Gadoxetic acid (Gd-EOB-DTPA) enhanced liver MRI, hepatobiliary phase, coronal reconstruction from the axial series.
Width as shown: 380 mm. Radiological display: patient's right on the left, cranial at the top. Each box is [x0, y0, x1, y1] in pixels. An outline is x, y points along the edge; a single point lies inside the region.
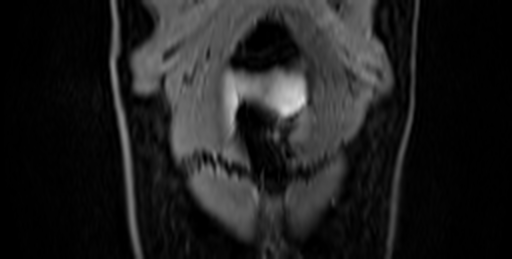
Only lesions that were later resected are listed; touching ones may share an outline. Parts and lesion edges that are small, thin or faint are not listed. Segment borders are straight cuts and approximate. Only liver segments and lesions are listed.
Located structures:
- Segment III: outline 271,73 301,74 305,95 293,112 276,112 274,108 268,108 254,96 240,92 238,81 241,77 268,77
- Segment IV: outline 229,73 232,73 237,78 237,83 239,86 237,104 233,110 233,120 231,124 228,120 228,114 224,104 224,82
No lesion that was later resected is cut by this slice.